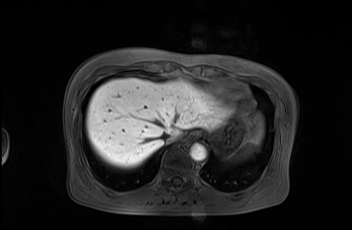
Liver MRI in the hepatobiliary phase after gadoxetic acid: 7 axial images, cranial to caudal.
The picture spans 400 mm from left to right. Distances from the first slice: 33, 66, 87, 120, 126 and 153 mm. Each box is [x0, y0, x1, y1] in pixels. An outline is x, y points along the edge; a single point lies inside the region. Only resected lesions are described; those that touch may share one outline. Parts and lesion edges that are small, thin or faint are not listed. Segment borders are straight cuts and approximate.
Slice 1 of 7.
Shows S1, S2, S4, S7 and S8.
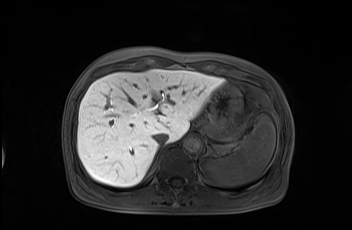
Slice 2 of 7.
Shows S1, S2, S4, S7 and S8.
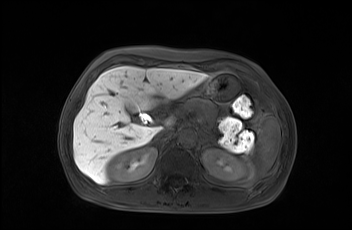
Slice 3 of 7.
Shows S1, S3, S4, S5 and S6.
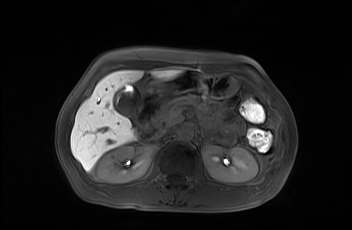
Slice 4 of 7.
Shows S3, S4, S5 and S6.
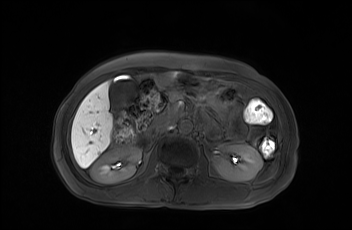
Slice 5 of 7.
Shows S5 and S6. Lesion at [92, 122, 101, 128], lying in S5, 12 mm across on this slice.
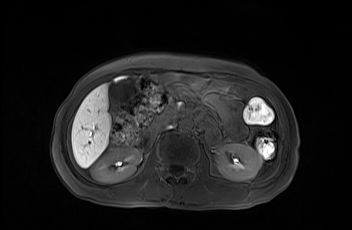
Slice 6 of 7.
Shows S5 and S6.
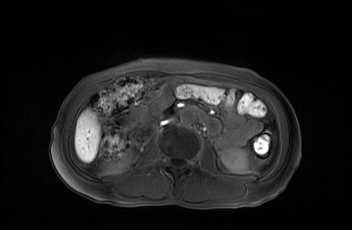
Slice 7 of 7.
Shows the liver.
Summary: lesion in S5, up to 12 mm across; later resected. Pathology result on record: focal nodular hyperplasia.